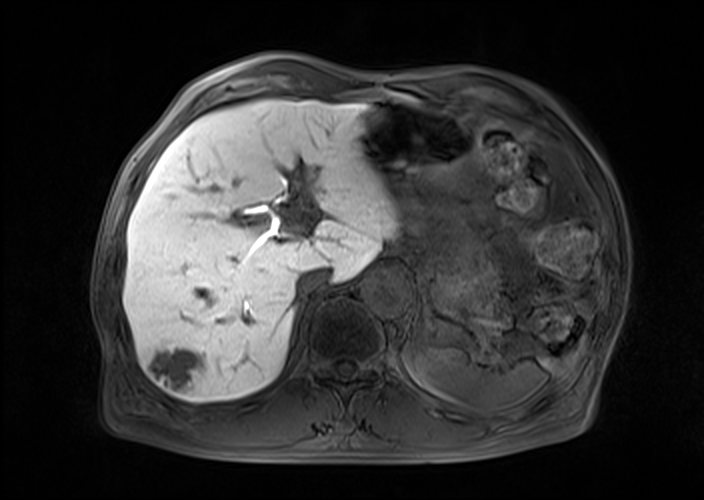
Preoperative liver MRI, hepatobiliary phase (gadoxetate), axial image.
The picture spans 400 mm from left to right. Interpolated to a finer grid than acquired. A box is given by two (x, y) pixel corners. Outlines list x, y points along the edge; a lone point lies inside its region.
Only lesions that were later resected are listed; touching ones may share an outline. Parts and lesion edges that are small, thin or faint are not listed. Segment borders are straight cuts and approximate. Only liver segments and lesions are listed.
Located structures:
- Segment I (caudate lobe): outline (322, 220) (339, 220) (366, 236) (381, 240) (381, 251) (357, 275) (339, 283) (332, 283) (334, 268) (331, 265) (298, 273) (280, 242) (311, 238)
- Segment III (left lateral section, inferior): (294, 100)-(399, 239)
- Segment IV (left medial section): outline (256, 100) (293, 100) (293, 163) (283, 176) (277, 197) (259, 203) (242, 203) (176, 138) (200, 116)
- Segment V (right anterior section, inferior): outline (174, 140) (241, 202) (229, 210) (229, 221) (236, 228) (253, 230) (264, 240) (279, 242) (285, 257) (299, 274) (295, 287) (122, 287) (128, 216) (134, 209) (142, 184) (146, 183) (146, 176)
- Segment VI (right posterior section, inferior): (122, 288)-(295, 401)
- Liver lesion: (150, 350)-(205, 391); in segment VI; longest diameter 32 mm here; hypointense relative to the liver